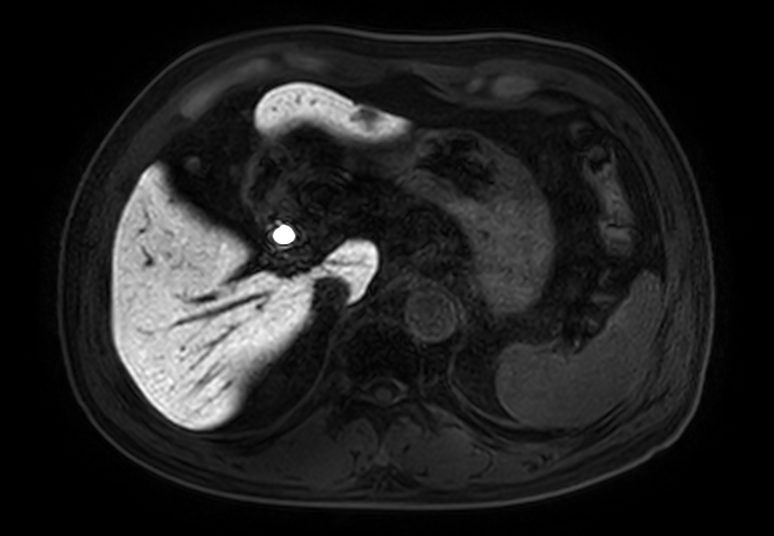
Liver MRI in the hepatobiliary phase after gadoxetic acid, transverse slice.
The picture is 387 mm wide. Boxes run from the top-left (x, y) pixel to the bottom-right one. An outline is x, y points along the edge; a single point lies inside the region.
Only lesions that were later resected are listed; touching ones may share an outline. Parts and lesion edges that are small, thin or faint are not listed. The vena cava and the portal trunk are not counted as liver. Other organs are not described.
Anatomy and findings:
- Liver: outline 160,162 173,164 193,209 247,252 238,280 254,272 309,276 348,244 367,244 377,254 373,281 355,299 337,277 311,280 313,297 301,325 296,329 294,321 279,341 243,362 229,411 207,427 172,421 146,401 124,371 114,339 118,232 138,184 and outline 286,82 319,86 360,108 383,108 386,112 393,112 401,122 401,129 385,141 364,141 323,117 288,117 264,135 254,123 254,110 260,94 275,90
- Spleen: outline 644,272 661,280 661,301 645,357 619,399 599,417 577,425 530,425 512,417 496,393 502,354 522,346 554,354 581,352 606,329 608,318 630,297 632,282